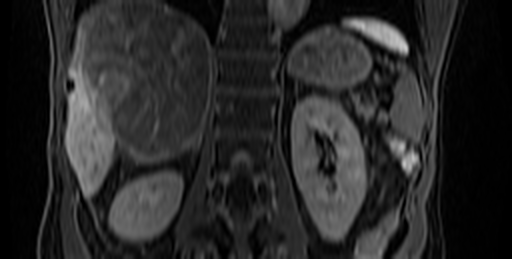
Gd-EOB-DTPA MRI, hepatobiliary phase, before liver resection, coronal reconstruction from the axial series.
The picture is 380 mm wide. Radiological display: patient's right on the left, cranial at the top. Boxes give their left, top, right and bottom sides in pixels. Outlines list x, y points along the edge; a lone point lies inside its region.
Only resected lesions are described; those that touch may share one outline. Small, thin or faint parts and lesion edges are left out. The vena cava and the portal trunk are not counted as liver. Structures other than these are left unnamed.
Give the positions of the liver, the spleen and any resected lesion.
The liver occupies box left=64, top=0, right=215, bottom=197 and outline (345, 16) (376, 16) (384, 24) (394, 24) (396, 28) (401, 29) (399, 35) (404, 36) (409, 41) (407, 51) (402, 56) (397, 56) (397, 48) (389, 48) (387, 44) (379, 44) (366, 31) (356, 31) (354, 27) (342, 27). The spleen is seen at left=392, top=65, right=421, bottom=141. Hepatic lesion: left=78, top=0, right=213, bottom=161, longest diameter 128 mm here, hypointense relative to the liver.